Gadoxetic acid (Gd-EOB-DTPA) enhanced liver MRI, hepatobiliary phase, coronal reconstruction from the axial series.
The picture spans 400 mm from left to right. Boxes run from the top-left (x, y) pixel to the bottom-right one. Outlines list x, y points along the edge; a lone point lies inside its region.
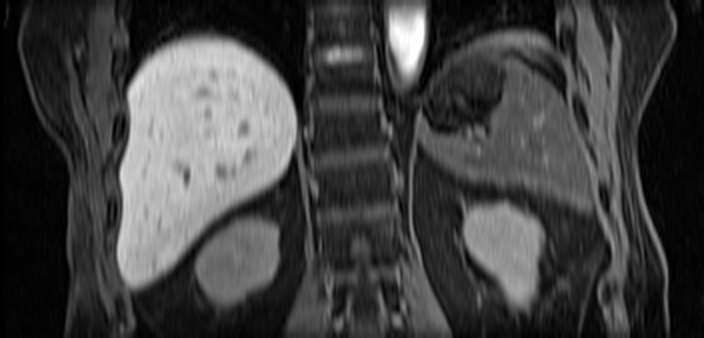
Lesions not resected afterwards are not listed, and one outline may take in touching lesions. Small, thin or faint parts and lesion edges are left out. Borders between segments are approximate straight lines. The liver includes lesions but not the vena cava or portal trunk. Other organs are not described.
The liver occupies (116, 37) to (297, 289). Spleen: outline 507,58 542,74 559,96 587,165 590,210 577,210 527,179 459,173 426,146 421,132 429,137 488,135 502,109.